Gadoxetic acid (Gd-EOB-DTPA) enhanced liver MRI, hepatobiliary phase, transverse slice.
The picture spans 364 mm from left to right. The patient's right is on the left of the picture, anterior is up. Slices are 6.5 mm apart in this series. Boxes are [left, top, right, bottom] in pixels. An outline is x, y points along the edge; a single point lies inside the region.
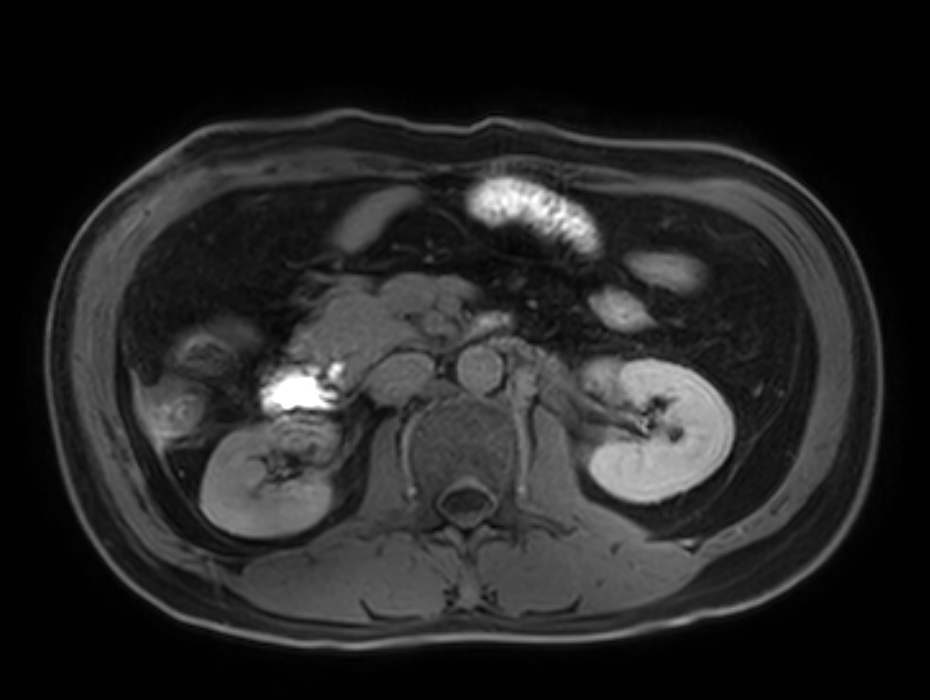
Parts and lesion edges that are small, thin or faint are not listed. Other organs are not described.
The right paraspinal muscle group (erector spinae) lies at [245, 523, 457, 618]. Left paraspinal muscle group (erector spinae): [480, 529, 687, 613].